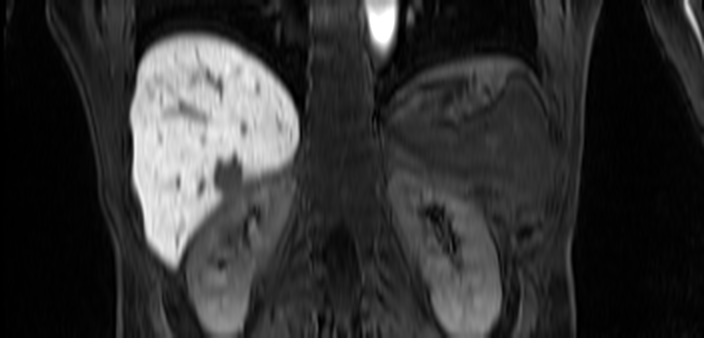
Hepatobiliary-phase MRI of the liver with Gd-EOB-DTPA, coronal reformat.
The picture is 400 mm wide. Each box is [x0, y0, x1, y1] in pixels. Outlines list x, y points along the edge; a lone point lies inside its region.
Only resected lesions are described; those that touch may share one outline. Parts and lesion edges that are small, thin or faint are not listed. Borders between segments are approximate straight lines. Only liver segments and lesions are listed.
{"segment VI": "outline 148,137 298,137 299,141 284,168 273,168 249,180 254,189 223,189 219,204 211,207 187,239 179,262 167,268 148,241 138,180 132,178 134,148 142,148", "segment VII": "outline 167,32 218,32 260,58 295,107 297,136 148,136 141,131 141,127 166,127 169,116 192,111 197,100 206,98 194,77 200,72 198,62 151,57 146,51", "segment VIII": "outline 145,52 151,58 198,63 199,72 193,77 205,98 197,99 192,110 169,115 166,126 141,126 139,130 147,136 134,136 130,120 134,70 136,59", "focal liver lesion": "outline 225,158 240,158 241,159 241,162 243,165 243,178 245,180 249,180 249,183 251,185 255,186 254,189 217,189 216,188 214,180 212,178 212,170 213,169 220,169 222,167; measuring 26 mm on this slice; hypointense to the surrounding liver"}